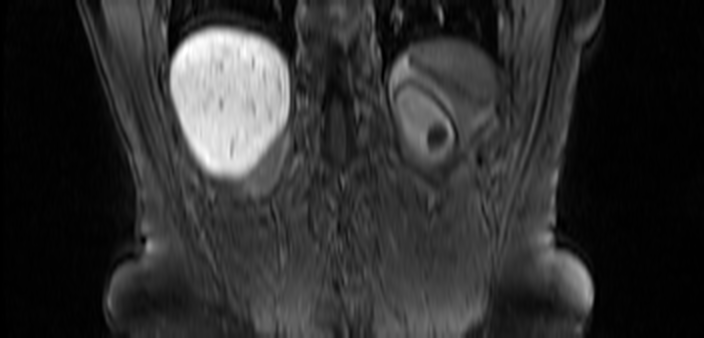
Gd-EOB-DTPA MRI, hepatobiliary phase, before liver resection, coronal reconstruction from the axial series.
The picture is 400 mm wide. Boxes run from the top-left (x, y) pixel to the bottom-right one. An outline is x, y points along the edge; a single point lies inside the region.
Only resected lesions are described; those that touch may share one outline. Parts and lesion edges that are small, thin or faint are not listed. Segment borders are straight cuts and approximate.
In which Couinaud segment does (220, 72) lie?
Segment VII.
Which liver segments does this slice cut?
Segments VI and VII.